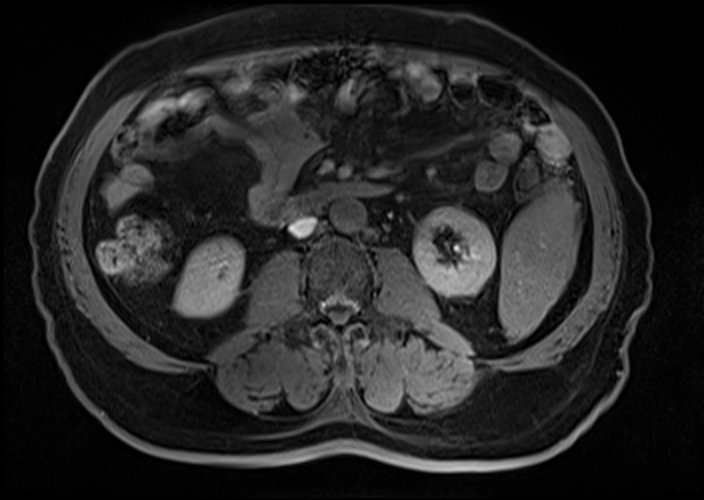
Hepatobiliary-phase MRI of the liver with Gd-EOB-DTPA, axial slice.
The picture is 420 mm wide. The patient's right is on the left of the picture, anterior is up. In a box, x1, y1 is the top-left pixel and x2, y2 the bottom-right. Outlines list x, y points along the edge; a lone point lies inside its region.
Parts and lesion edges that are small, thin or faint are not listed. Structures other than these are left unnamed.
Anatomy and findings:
- Spleen: x1=498 y1=190 x2=573 y2=333
- Right back muscle group (paraspinal): x1=216 y1=342 x2=331 y2=415
- Left back muscle group (paraspinal): x1=352 y1=334 x2=475 y2=415